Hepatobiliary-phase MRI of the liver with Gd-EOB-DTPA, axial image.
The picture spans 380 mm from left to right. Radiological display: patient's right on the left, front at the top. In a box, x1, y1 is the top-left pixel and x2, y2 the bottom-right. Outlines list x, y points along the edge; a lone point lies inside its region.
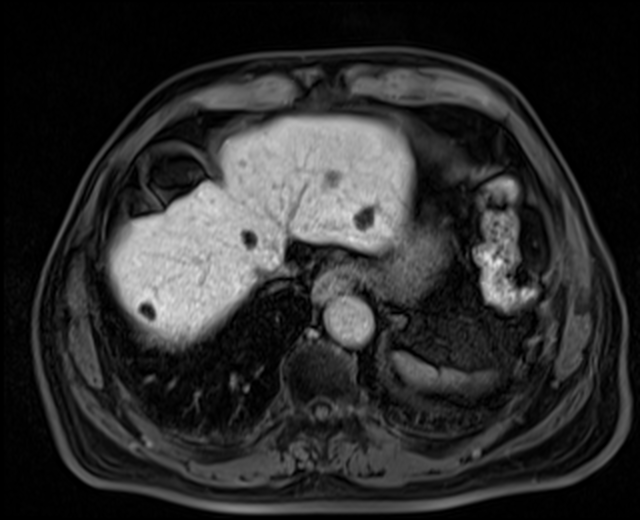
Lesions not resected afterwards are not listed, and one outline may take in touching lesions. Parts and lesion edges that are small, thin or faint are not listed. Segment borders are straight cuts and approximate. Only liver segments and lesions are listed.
{"S2": "outline 306,114 355,116 383,122 405,140 411,156 411,201 399,239 389,251 381,255 362,255 335,243 310,243 301,237 290,237", "S4": "outline 282,114 305,114 295,180 295,207 289,239 279,261 256,273 170,213 168,208 178,196 197,190 202,184 213,184 222,177 216,158 226,136 231,136 238,128 253,126", "S7": "outline 246,280 251,280 251,287 219,319 189,335 162,335 146,329 130,317 136,310", "S8": "outline 168,212 245,264 255,272 255,277 126,313 112,285 110,256 114,253 116,238 134,220"}
No resected lesion lies on this slice.